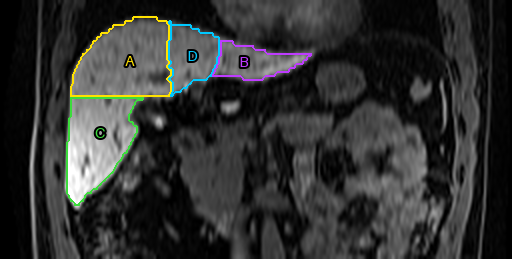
Hepatobiliary-phase MRI of the liver with Gd-EOB-DTPA, coronal reformatted image, with lettered outlines.
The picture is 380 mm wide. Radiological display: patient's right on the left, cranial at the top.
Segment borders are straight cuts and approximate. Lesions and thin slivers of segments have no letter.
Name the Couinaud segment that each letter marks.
A: segment VIII
B: segment II
C: segment V
D: segment IV